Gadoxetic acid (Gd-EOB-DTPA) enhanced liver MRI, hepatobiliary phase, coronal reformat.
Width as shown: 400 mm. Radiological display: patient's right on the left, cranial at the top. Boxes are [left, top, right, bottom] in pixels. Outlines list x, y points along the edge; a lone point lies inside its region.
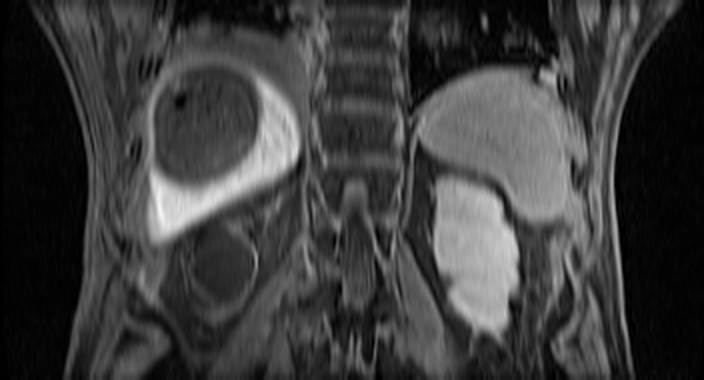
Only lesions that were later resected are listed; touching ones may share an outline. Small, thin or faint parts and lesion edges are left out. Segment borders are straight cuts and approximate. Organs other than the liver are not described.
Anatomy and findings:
- S6: outline 150,153 295,153 295,156 293,162 268,184 259,184 256,189 237,194 220,210 209,210 198,221 183,226 179,236 169,236 166,242 151,242
- S7: outline 177,53 236,53 239,58 252,58 257,64 255,72 266,74 267,83 274,84 275,93 287,101 295,122 297,151 147,152 150,96 156,93 156,80 166,59
- Lesion: outline 179,63 240,63 255,75 263,101 261,130 249,162 229,175 228,184 205,184 198,194 173,189 164,178 154,178 158,170 150,167 154,101 162,88 156,80; lying in S7 with extension into S6; longest diameter 81 mm here; hypointense to the surrounding liver